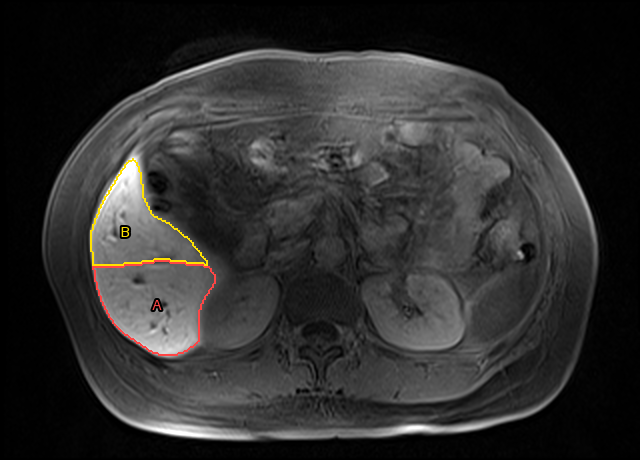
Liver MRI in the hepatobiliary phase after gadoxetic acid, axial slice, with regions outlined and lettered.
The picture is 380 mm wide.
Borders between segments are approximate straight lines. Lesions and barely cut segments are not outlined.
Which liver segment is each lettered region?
A: segment 6
B: segment 5